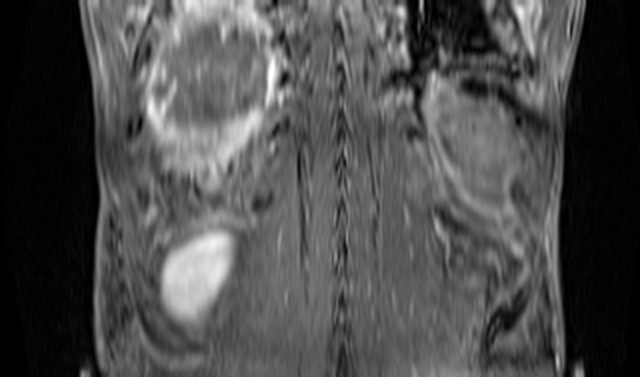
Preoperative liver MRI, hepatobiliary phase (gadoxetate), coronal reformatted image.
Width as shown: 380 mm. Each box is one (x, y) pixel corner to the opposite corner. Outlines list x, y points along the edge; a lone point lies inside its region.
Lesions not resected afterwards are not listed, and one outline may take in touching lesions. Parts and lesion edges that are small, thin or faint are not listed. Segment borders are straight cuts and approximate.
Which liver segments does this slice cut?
Couinaud segment VII.
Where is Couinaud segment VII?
Outline 182,0 245,0 257,7 253,22 273,36 267,42 275,48 273,110 218,164 171,158 146,110 146,72 154,57 148,48 177,12 188,10.
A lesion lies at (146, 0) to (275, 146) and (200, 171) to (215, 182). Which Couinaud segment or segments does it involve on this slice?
Couinaud segment VII.
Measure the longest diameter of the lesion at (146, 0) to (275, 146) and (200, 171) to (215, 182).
About 93 mm (largest piece).
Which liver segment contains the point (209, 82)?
Couinaud segment VII.